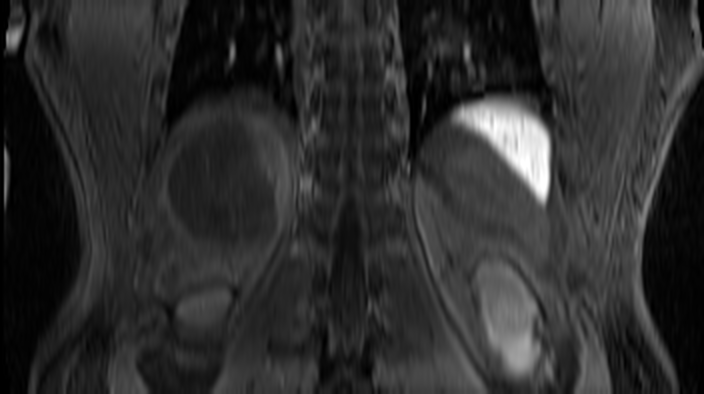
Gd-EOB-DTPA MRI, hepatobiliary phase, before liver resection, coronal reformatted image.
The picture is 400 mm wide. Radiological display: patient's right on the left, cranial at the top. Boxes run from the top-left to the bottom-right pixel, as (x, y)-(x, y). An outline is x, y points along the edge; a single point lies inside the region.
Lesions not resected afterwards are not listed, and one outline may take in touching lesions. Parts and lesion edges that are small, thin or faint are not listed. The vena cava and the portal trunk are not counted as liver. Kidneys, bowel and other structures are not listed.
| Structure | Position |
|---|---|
| liver | box (158, 105)-(295, 270) and outline (473, 99) (516, 99) (523, 111) (532, 111) (547, 124) (551, 189) (547, 192) (544, 208) (516, 173) (508, 170) (484, 136) (473, 134) (464, 122) (457, 122) (452, 115) (461, 105) (470, 105) |
| spleen | outline (441, 135) (474, 135) (485, 143) (487, 154) (501, 161) (509, 179) (527, 186) (527, 195) (543, 210) (544, 251) (525, 251) (510, 227) (475, 221) (466, 213) (452, 186) (442, 183) (442, 161) (432, 146) |
| liver lesion | (160, 117)-(291, 264); measuring 92 mm on this slice |